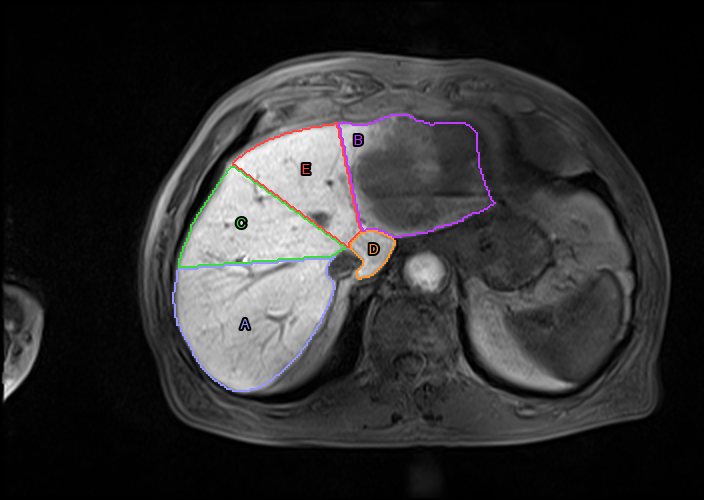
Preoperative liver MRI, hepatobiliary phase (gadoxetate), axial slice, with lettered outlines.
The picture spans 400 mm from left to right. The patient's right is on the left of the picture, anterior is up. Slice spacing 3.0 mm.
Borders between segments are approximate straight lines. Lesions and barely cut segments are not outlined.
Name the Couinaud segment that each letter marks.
A: segment 7
B: segment 2
C: segment 8
D: segment 1
E: segment 4